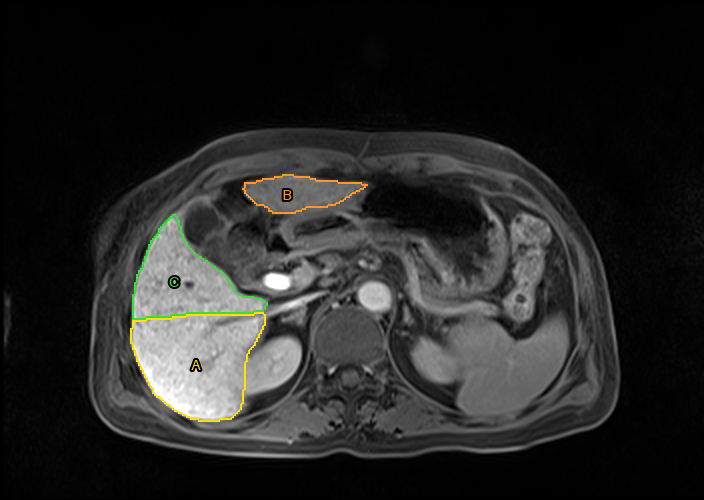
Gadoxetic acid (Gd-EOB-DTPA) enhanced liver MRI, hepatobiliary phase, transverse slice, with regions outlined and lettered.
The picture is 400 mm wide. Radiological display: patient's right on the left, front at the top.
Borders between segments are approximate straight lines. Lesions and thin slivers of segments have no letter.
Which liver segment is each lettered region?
A: segment VI
B: segment III
C: segment V